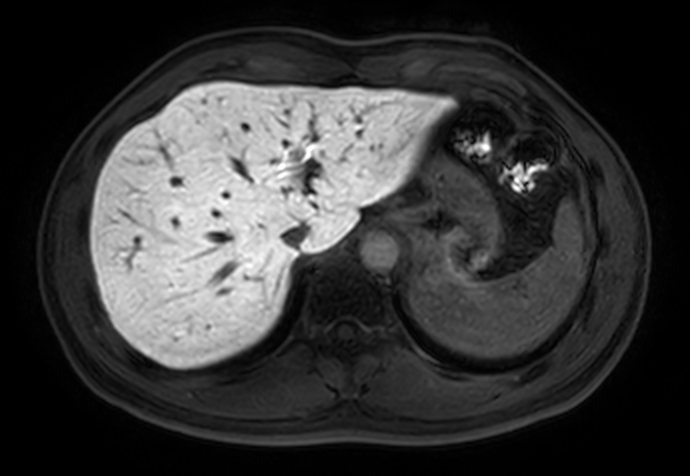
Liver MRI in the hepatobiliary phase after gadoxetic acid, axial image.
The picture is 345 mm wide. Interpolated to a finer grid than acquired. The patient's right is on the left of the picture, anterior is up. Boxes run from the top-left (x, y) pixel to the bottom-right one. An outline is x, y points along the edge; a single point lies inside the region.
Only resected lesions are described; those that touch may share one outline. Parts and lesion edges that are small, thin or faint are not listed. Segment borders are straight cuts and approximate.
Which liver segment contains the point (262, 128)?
Segment 4.
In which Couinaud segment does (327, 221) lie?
Segment 1.
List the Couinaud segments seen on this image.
Segments 1, 2, 4, 7 and 8.